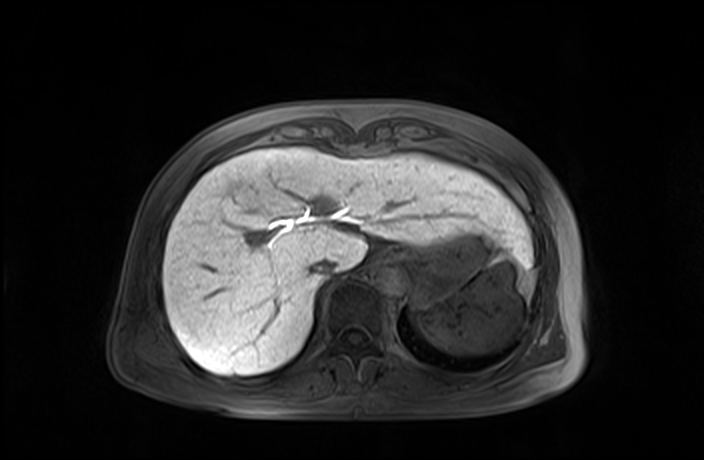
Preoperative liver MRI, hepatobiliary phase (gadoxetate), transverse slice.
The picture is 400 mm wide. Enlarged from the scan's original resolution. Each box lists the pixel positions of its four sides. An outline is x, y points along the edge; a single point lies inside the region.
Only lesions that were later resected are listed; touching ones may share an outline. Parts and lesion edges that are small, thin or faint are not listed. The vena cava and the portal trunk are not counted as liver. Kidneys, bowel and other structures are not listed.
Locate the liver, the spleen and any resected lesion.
The liver lies at outline (270, 146) (336, 158) (415, 152) (471, 170) (523, 218) (533, 263) (524, 267) (487, 231) (372, 233) (314, 197) (307, 217) (361, 238) (363, 259) (345, 271) (329, 259) (311, 264) (319, 276) (311, 321) (287, 361) (249, 373) (208, 369) (168, 315) (166, 240) (210, 170). The spleen occupies left=426, top=264, right=521, bottom=351.
No resected lesion lies on this slice.